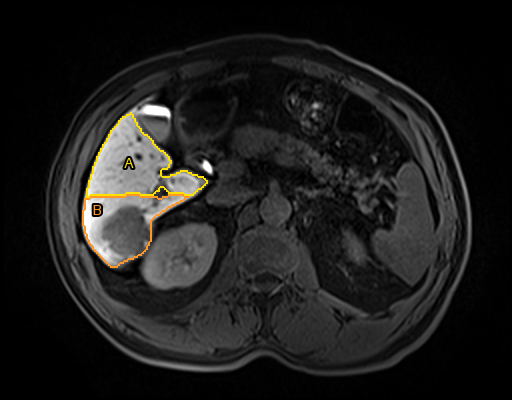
Hepatobiliary-phase MRI of the liver with Gd-EOB-DTPA, axial slice, with regions outlined and lettered.
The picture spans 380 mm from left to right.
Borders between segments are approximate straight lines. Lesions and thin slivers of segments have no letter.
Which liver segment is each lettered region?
A: segment V
B: segment VI